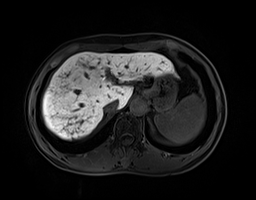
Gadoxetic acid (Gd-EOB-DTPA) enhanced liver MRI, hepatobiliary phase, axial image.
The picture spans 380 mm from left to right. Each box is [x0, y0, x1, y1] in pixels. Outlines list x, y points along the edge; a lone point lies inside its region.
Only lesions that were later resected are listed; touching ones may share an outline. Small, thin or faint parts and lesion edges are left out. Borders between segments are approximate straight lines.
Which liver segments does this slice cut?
Segments I, II, IV, VII and VIII.
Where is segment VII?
Outline 43,104 102,105 102,116 97,124 87,134 79,137 63,138 52,131 46,125 43,115.
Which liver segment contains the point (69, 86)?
Segment VIII.
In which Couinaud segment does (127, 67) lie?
Segment II.
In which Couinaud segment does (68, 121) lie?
Segment VII.